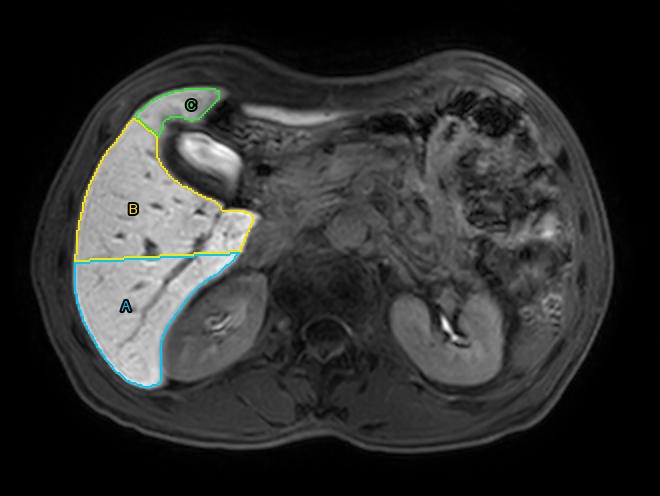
Hepatobiliary-phase MRI of the liver with Gd-EOB-DTPA, axial slice, with regions outlined and lettered.
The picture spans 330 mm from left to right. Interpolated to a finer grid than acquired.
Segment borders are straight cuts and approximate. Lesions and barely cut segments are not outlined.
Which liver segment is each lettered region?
A: segment VI
B: segment V
C: segment IV